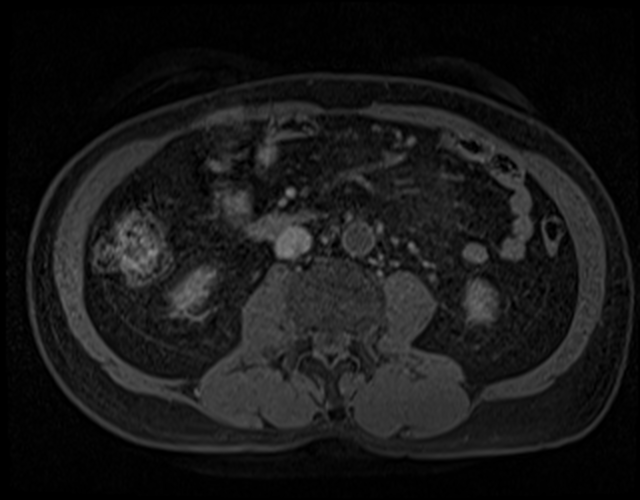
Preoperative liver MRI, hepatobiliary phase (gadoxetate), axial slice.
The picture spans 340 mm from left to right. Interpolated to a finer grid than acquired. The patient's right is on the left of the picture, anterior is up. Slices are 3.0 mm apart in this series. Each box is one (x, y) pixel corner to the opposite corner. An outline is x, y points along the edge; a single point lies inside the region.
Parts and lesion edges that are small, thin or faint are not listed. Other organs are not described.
The right paraspinal muscle group (erector spinae) is seen at outline 252,368 282,376 299,372 315,382 325,399 305,394 321,410 313,425 282,429 266,419 265,427 256,429 202,405 196,390 204,382. The left paraspinal muscle group (erector spinae) occupies outline 386,364 407,370 412,380 437,378 461,386 467,396 465,417 429,435 418,435 411,423 393,435 376,435 362,427 354,404 340,395 338,380 344,374 361,374 369,380.